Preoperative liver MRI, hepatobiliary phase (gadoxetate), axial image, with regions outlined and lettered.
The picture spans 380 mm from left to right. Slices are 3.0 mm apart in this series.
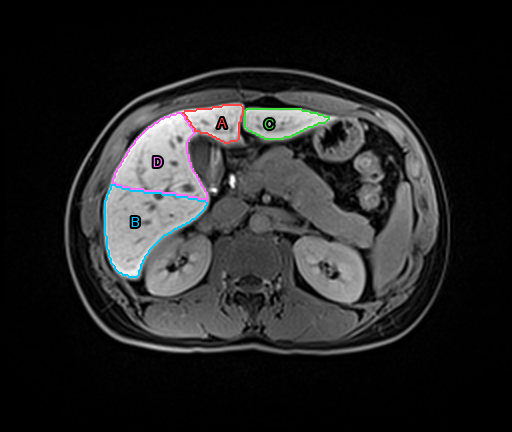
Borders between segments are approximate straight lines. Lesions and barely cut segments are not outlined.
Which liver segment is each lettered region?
A: segment IV
B: segment VI
C: segment III
D: segment V